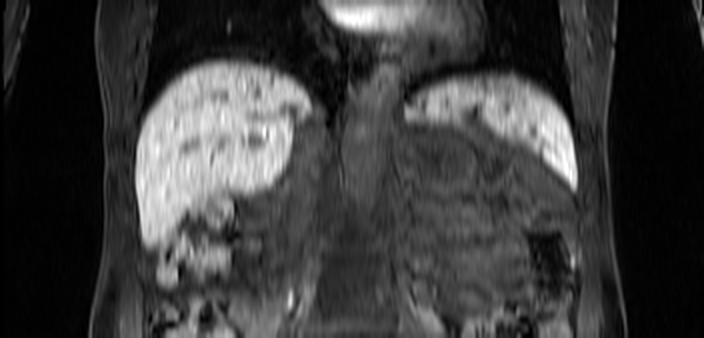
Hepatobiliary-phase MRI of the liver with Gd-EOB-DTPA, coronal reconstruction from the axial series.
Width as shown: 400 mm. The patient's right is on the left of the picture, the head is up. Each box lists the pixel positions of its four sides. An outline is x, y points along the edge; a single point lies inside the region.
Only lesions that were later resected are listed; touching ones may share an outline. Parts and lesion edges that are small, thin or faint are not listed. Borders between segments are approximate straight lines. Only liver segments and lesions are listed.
{"Couinaud segment II": "(473, 97)", "Couinaud segment III": "(552, 138)", "Couinaud segment VI": "(177, 160)", "Couinaud segment VII": "(229, 91)"}